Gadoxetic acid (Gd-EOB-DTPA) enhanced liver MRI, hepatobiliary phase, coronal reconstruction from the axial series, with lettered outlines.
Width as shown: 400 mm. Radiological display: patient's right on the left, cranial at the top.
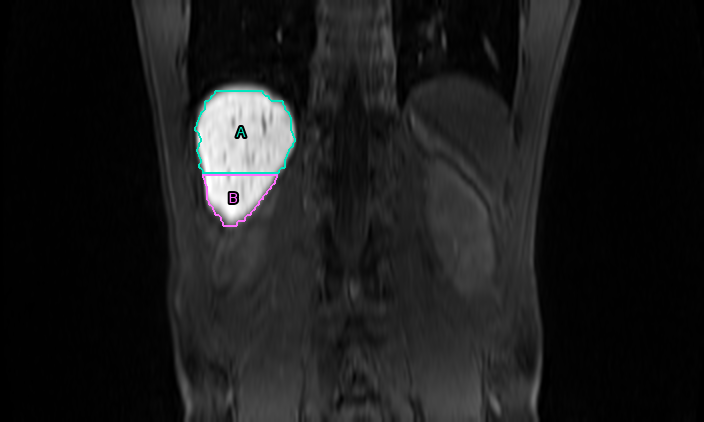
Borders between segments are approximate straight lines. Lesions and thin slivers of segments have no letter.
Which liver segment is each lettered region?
A: segment 7
B: segment 6